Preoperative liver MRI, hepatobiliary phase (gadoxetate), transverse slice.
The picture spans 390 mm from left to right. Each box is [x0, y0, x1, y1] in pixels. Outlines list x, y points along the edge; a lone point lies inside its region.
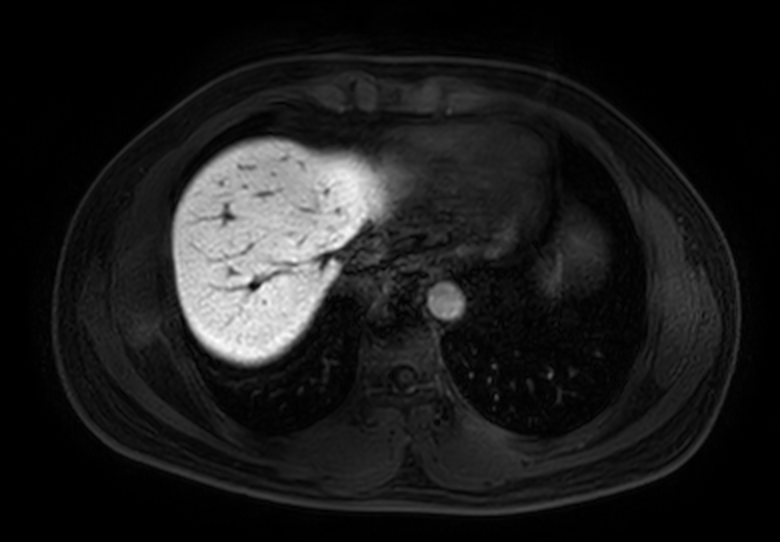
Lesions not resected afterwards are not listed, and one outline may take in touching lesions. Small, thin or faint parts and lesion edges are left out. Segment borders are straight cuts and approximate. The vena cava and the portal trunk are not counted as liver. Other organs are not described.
The liver occupies [172, 142, 381, 359].